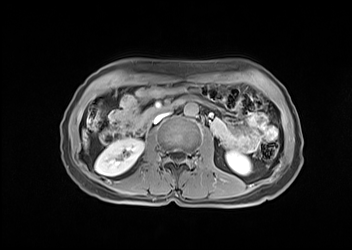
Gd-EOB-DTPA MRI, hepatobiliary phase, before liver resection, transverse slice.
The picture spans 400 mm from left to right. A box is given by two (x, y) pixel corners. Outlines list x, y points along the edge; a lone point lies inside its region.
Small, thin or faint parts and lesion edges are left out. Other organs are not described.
The right back muscle group (paraspinal) occupies (116, 169)-(172, 195). The left back muscle group (paraspinal) occupies (179, 173)-(244, 198).